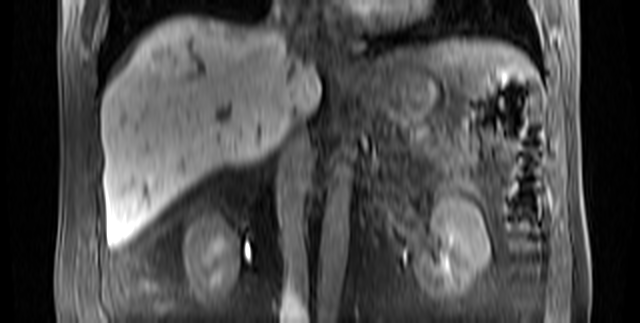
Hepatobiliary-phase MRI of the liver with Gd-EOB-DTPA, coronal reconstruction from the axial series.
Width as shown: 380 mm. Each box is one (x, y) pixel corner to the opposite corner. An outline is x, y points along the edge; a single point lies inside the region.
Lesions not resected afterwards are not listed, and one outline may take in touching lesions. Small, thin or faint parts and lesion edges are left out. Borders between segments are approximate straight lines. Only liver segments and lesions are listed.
Segment 1 occupies outline 294,66 313,66 319,77 321,94 314,110 308,115 295,115 287,129 282,130 274,101 285,80 290,79. Segment 5 lies at outline 103,101 273,101 281,134 257,160 235,160 232,166 206,171 122,241 118,223 106,205. Segment 6: outline 108,212 109,215 113,218 113,220 117,223 121,233 121,245 120,246 109,246 108,245 110,240 108,235. Segment 8 occupies outline 173,15 206,15 209,20 224,20 227,25 238,25 241,30 274,30 281,36 287,61 285,79 275,99 104,100 110,82 126,69 144,36.
No lesion that was later resected is cut by this slice.